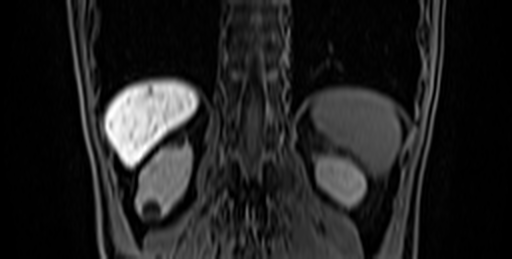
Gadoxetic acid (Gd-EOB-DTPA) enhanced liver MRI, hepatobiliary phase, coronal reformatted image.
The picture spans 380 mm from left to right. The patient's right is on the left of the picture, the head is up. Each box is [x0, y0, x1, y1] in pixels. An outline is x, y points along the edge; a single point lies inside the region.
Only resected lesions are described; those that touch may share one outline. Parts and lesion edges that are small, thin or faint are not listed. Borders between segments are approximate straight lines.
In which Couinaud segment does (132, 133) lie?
Segment 6.
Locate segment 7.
Outline 139,81 182,81 187,89 193,90 193,99 197,102 195,112 108,112 112,108 112,102 118,99 120,90 134,89.
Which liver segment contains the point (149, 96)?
Segment 7.
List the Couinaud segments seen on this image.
Segments 6 and 7.
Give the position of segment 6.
Outline 108,113 192,113 193,116 185,116 177,128 173,128 166,137 154,141 140,161 127,165 120,160 116,146 112,144 108,134 102,132 106,128 104,118.